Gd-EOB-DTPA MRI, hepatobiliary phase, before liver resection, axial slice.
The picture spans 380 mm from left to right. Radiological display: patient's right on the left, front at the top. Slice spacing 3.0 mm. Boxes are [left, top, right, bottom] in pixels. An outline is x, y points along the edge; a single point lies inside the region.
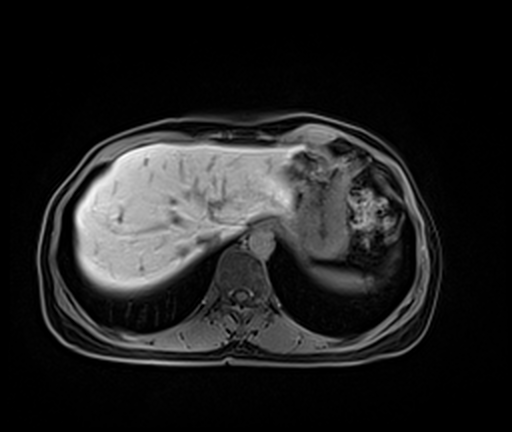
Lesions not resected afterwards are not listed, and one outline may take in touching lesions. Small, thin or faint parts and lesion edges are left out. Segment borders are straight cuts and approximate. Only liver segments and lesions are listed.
Segment I (caudate lobe) lies at outline 212,222 229,222 230,224 243,224 243,227 237,233 234,233 233,235 230,235 229,237 220,237 217,233 206,233 206,228 208,227 208,224 211,224. Segment II (left lateral section, superior): outline 202,144 230,148 293,148 295,151 283,168 283,177 291,188 291,217 282,217 277,213 262,213 250,217 245,223 216,221 210,186 204,169. Segment IV (left medial section): outline 152,144 201,146 203,169 215,220 207,224 205,233 182,219 165,203 114,167 114,162 126,152. Segment VII (right posterior section, superior) is seen at outline 192,244 197,244 199,251 183,267 165,279 141,287 104,287 90,279 82,267 82,264 94,262 133,260. Segment VIII (right anterior section, superior): outline 112,166 199,230 203,235 199,236 197,243 133,259 80,263 76,210 90,186.
No lesion that was later resected is cut by this slice.